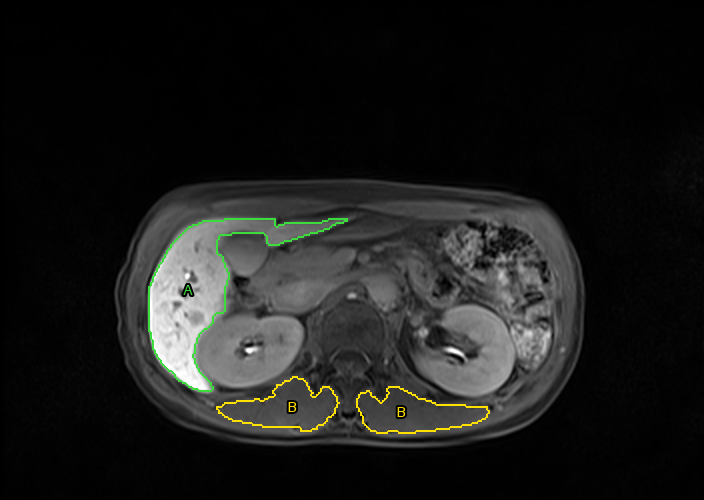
Hepatobiliary-phase MRI of the liver with Gd-EOB-DTPA, axial slice, with regions outlined and lettered.
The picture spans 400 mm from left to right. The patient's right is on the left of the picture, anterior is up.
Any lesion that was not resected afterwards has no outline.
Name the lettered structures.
A: liver
B: paraspinal musculature